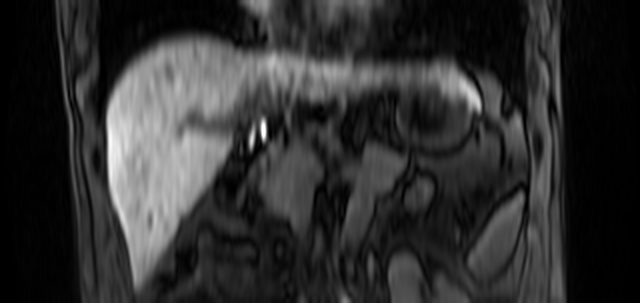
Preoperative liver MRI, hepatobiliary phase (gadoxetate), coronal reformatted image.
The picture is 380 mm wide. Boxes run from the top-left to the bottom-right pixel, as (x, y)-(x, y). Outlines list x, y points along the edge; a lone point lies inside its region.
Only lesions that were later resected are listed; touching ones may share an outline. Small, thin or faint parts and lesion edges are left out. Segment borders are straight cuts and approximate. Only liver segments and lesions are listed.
{"segment II": "outline (292, 56) (309, 56) (311, 61) (355, 61) (357, 66) (371, 66) (373, 71) (430, 71) (432, 66) (455, 66) (457, 71) (469, 72) (475, 89) (415, 90) (412, 85) (407, 85) (404, 90) (289, 90)", "segment III": "outline (304, 91) (353, 91) (353, 94) (352, 95) (323, 95) (320, 100) (313, 100) (310, 95) (305, 95)", "segment IV": "outline (246, 51) (289, 51) (291, 64) (285, 89) (246, 90)", "segment V": "outline (106, 121) (188, 121) (203, 131) (222, 131) (224, 136) (231, 137) (225, 160) (193, 205) (179, 218) (163, 251) (157, 253) (155, 261) (137, 281) (126, 233) (110, 190)", "segment VIII": "outline (179, 30) (206, 30) (208, 35) (228, 40) (235, 51) (245, 51) (245, 94) (216, 120) (207, 120) (204, 115) (187, 115) (185, 120) (106, 120) (116, 82) (130, 61) (157, 40) (177, 35)"}
No resected lesion lies on this slice.